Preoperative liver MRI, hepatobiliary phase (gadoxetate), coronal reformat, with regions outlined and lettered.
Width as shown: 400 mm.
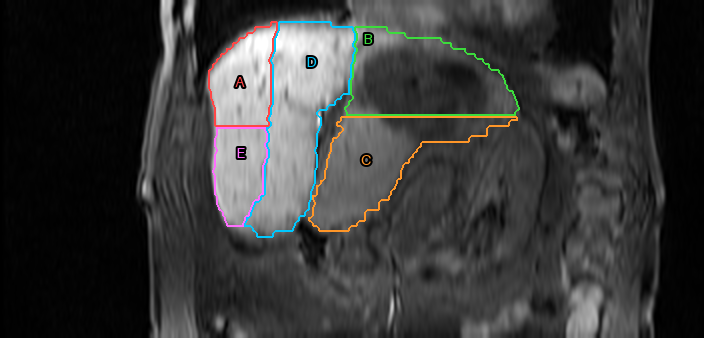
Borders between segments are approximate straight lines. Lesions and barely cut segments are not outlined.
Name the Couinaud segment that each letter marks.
A: S8
B: S2
C: S3
D: S4
E: S5